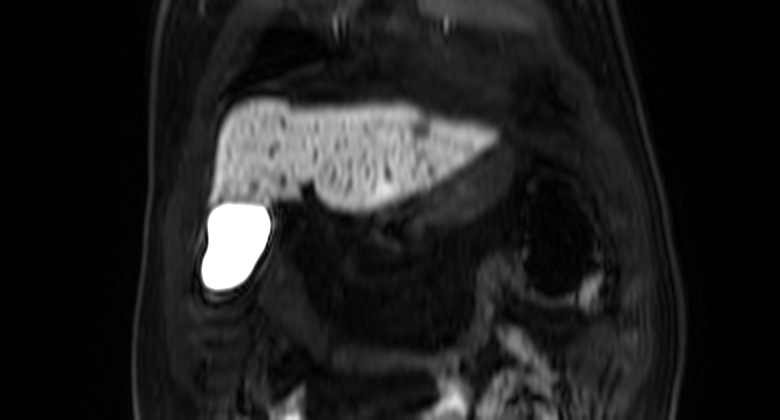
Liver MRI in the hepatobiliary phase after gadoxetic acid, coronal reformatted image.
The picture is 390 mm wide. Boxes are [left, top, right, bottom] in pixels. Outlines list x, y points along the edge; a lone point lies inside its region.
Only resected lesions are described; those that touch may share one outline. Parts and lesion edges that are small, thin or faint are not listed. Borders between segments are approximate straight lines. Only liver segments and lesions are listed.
Couinaud segment II: [318, 104, 495, 139]. Couinaud segment III lies at [314, 140, 493, 215]. Couinaud segment IV is seen at [206, 104, 319, 203]. The focal liver lesion occupies [412, 124, 429, 135], lying in Couinaud segment II, measuring 8 mm on this slice, hypointense relative to the liver.